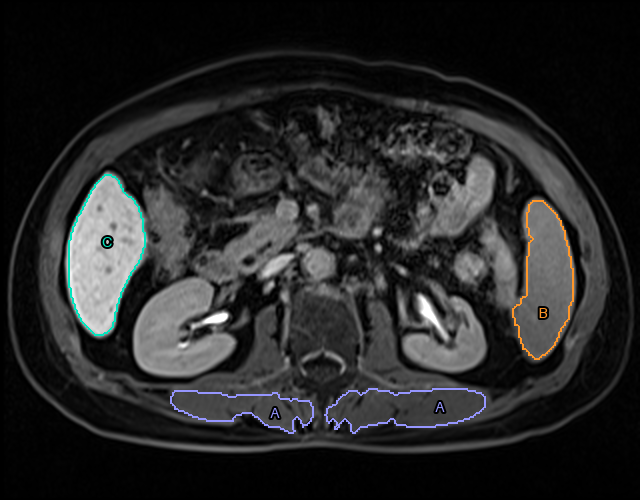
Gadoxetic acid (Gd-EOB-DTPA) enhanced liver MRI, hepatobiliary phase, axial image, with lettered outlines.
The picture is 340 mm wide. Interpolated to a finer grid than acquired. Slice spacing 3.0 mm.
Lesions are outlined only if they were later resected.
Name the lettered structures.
A: paraspinal musculature
B: spleen
C: liver